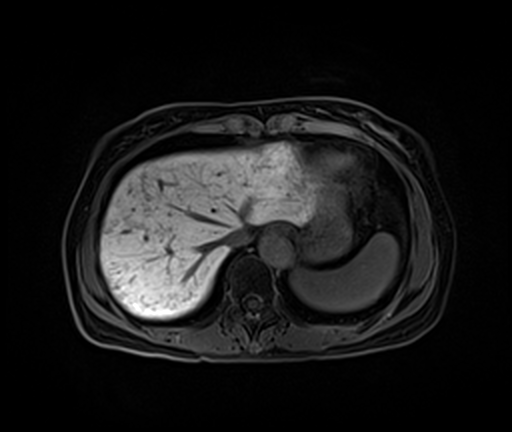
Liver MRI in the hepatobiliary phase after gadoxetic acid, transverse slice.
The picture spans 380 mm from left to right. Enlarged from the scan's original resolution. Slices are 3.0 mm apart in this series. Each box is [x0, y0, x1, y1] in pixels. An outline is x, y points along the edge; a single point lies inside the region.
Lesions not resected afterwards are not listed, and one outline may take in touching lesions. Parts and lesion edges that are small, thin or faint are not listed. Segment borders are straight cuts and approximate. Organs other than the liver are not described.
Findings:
- Couinaud segment II: (266, 184)
- Couinaud segment IV: (184, 181)
- Couinaud segment VII: (170, 285)
- Couinaud segment VIII: (136, 228)